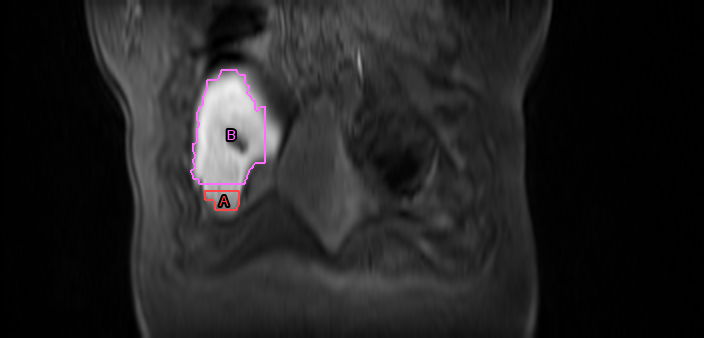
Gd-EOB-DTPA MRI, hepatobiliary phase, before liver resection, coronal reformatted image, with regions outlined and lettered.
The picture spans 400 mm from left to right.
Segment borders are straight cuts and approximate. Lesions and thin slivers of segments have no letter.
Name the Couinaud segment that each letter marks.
A: segment III (left lateral section, inferior)
B: segment IV (left medial section)